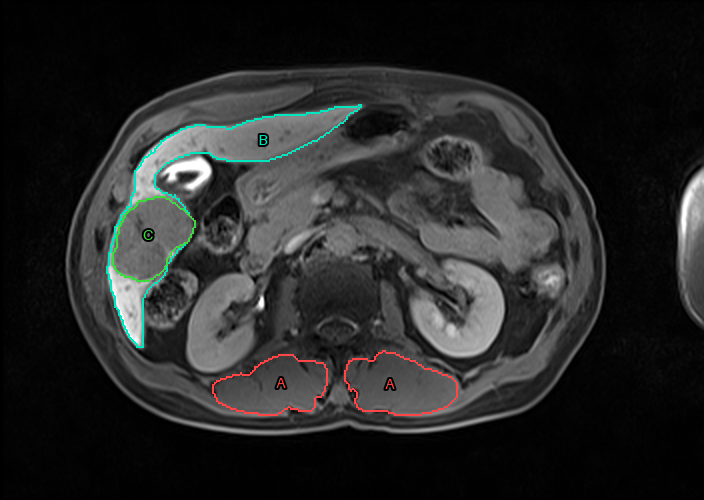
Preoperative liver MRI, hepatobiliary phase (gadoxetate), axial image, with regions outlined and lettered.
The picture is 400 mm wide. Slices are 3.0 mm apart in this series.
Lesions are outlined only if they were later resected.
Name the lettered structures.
A: paraspinal muscle group (erector spinae)
B: liver
C: lesion (later resected)